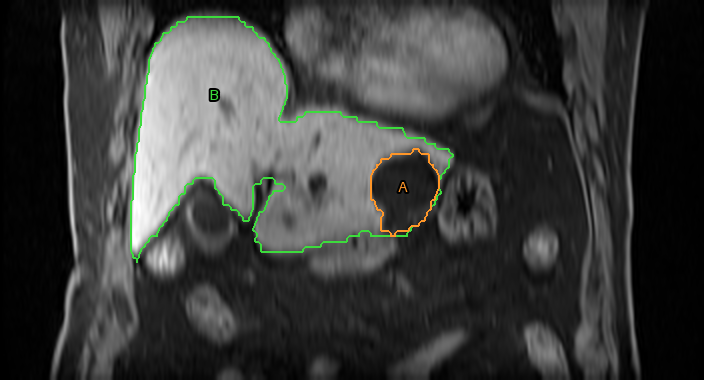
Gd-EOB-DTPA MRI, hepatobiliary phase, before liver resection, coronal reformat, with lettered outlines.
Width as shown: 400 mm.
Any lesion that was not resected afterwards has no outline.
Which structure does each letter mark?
A: focal liver lesion (later resected)
B: liver